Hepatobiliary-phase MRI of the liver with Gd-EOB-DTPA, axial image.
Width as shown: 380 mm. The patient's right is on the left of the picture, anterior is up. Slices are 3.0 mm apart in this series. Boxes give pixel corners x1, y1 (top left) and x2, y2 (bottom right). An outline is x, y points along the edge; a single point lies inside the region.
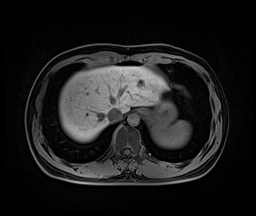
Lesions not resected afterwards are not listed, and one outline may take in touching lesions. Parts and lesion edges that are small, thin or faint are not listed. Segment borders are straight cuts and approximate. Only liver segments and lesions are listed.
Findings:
- Segment I: (123, 108)
- Segment II: (139, 86)
- Segment IV: (108, 77)
- Segment VII: (82, 127)
- Segment VIII: (82, 94)
- Focal liver lesion: x1=137 y1=80 x2=144 y2=87; in segment II; longest diameter 14 mm here; hypointense relative to the liver